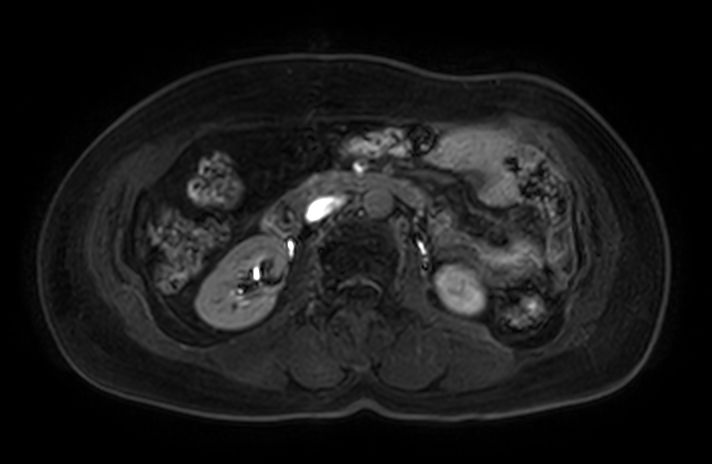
Gadoxetic acid (Gd-EOB-DTPA) enhanced liver MRI, hepatobiliary phase, transverse slice.
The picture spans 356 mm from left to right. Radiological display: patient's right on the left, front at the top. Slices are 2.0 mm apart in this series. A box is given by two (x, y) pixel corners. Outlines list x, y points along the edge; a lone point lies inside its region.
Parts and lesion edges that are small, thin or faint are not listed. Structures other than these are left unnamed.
{"right paraspinal muscle group (erector spinae)": "(212, 326)-(355, 389)", "left paraspinal muscle group (erector spinae)": "(378, 326)-(515, 389)"}